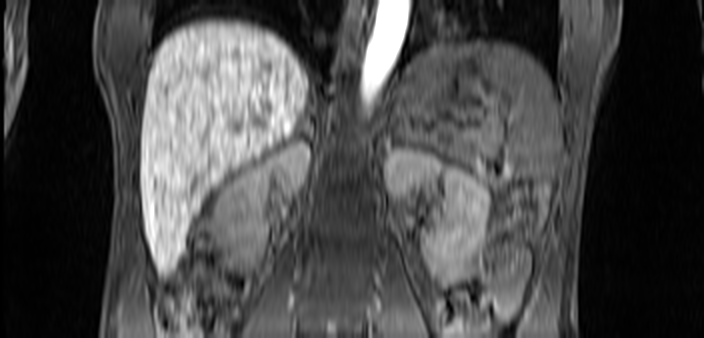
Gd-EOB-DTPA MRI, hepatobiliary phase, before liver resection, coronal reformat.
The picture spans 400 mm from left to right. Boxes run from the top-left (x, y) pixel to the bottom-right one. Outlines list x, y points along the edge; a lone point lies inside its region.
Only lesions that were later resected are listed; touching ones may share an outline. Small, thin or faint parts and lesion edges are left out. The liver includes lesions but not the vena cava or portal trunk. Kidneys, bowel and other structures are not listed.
{"liver": "outline 193,21 250,21 252,26 262,26 284,42 297,59 307,88 293,130 275,136 248,163 225,168 217,183 201,196 197,215 191,217 187,228 187,252 179,254 172,274 159,274 142,215 144,107 148,80 162,43", "spleen": "outline 496,48 513,48 545,75 559,128 555,149 559,167 548,173 531,173 514,151 508,135 512,130 508,107 492,83 486,61"}
No lesion that was later resected is cut by this slice.